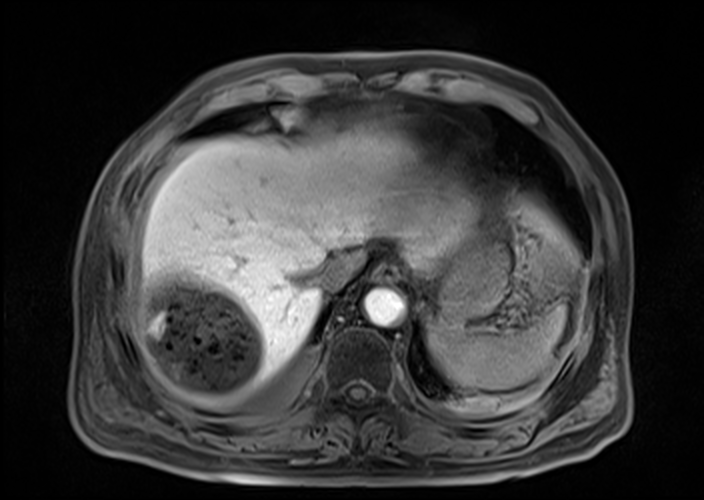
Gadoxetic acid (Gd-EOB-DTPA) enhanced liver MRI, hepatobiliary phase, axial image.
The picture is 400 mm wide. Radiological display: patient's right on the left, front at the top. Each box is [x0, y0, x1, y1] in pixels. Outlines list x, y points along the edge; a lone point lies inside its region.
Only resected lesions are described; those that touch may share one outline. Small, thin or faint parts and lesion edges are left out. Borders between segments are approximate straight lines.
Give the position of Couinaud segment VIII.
Outline 172,172 321,250 325,254 323,259 311,269 294,275 293,281 142,281 148,218 160,188.
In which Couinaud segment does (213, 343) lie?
Couinaud segment VII.
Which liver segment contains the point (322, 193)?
Couinaud segment IV.
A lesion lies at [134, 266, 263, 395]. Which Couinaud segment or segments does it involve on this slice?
Couinaud segment VII.
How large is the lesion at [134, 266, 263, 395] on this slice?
About 83 mm.
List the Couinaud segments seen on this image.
Couinaud segments II, IV, VII and VIII.